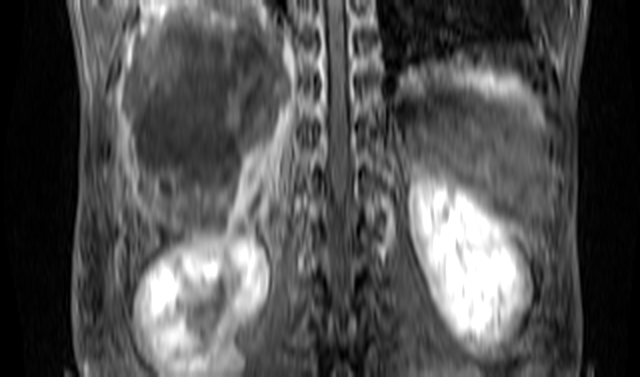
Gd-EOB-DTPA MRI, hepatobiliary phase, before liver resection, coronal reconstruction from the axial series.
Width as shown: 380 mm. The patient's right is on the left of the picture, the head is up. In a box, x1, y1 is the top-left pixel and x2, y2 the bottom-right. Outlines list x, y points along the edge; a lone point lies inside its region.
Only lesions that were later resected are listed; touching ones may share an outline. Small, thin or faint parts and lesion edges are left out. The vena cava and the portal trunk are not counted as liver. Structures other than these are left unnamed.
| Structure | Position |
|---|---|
| liver | x1=110 y1=0 x2=295 y2=235 and x1=456 y1=71 x2=533 y2=99 |
| spleen | x1=398 y1=106 x2=557 y2=235 |
| hepatic lesion | x1=118 y1=0 x2=293 y2=235; longest diameter 148 mm here; hypointense relative to the liver |